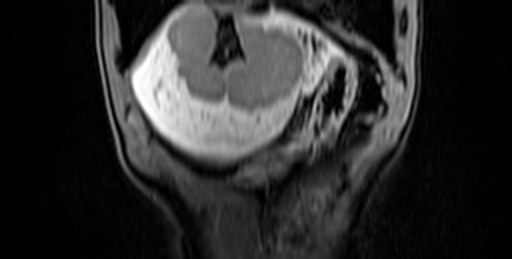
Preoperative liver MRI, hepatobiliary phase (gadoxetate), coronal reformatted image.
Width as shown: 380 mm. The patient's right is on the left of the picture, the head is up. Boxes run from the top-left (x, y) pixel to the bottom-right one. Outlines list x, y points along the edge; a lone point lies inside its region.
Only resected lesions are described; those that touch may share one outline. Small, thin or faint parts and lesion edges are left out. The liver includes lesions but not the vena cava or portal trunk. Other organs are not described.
The liver lies at outline 188,0 201,0 217,21 209,59 219,69 246,59 236,27 237,8 246,20 286,12 316,28 337,49 311,91 299,90 277,132 246,153 219,157 217,153 183,149 156,128 136,95 134,69 168,17. The hepatic lesion lies at outline 196,0 217,21 209,59 221,73 246,59 237,8 242,24 293,29 305,67 291,95 279,100 273,112 236,112 230,104 206,104 186,91 166,33, longest diameter 103 mm here, hypointense to the surrounding liver.